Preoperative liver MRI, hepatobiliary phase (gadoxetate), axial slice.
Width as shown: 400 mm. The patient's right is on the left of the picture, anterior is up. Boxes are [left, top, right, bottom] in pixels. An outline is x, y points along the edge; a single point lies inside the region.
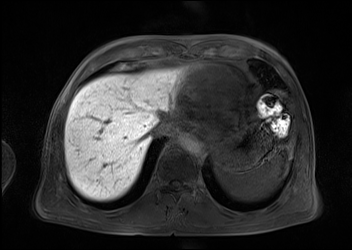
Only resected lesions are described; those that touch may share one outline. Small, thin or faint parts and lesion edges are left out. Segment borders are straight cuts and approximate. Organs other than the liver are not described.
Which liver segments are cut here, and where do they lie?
Segment II: outline 191,60 205,60 215,64 222,64 235,69 240,75 243,84 243,92 238,98 236,105 229,111 229,116 224,122 196,125 174,119 169,115 164,116 153,69 175,68. Segment IV lies at outline 151,69 152,69 163,114 163,116 158,118 155,124 87,84 96,78 112,73 122,72 139,74. Segment VII: outline 144,133 147,133 151,139 144,152 139,172 131,185 117,197 104,200 93,199 82,194 73,185 65,167 63,153. Segment VIII: outline 85,85 92,87 139,115 154,124 154,126 147,132 63,152 63,132 68,109 78,91. Lesion: outline 196,62 222,64 235,69 241,77 243,92 238,98 236,105 229,111 228,118 222,123 196,123 185,118 178,111 176,96 188,70 192,64, located in segment II, longest diameter 82 mm here, hypointense relative to the liver.